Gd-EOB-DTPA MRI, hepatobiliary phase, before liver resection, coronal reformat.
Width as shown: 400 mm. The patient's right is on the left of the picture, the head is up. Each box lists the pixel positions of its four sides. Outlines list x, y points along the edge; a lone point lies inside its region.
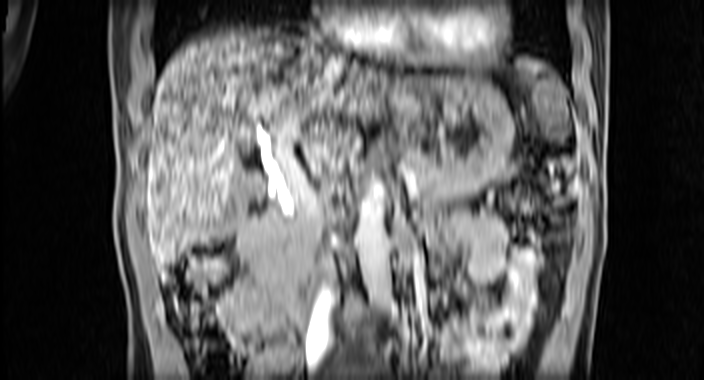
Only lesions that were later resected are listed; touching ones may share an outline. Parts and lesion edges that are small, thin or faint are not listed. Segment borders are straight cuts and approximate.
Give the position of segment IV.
Outline (253, 26) (274, 26) (285, 42) (310, 42) (325, 64) (323, 115) (305, 117) (313, 141) (292, 152) (240, 151) (242, 117) (254, 114) (258, 91) (270, 88) (258, 77).
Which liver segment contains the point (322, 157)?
Segment I.
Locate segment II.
Outline (322, 53) (350, 53) (357, 59) (355, 77) (343, 78) (341, 88) (368, 90) (369, 104) (375, 106) (374, 115) (355, 115) (352, 126) (343, 126) (340, 115) (324, 115) (326, 64) (322, 61).
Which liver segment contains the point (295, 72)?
Segment IV.
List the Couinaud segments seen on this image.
Segments I, II, III, IV, V and VIII.